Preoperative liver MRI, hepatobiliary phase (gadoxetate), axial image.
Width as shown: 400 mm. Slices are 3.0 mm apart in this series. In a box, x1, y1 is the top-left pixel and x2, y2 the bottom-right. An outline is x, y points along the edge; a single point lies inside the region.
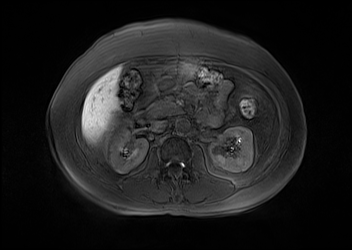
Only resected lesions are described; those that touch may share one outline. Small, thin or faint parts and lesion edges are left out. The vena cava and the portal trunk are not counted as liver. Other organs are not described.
{"liver": "outline 118,66 120,66 121,68 114,92 116,105 112,110 108,121 99,136 93,141 89,141 85,137 81,127 82,108 85,98 91,87 102,76", "right paraspinal muscle group": "(148, 191)", "left paraspinal muscle group": "(203, 189)"}
No resected lesion lies on this slice.